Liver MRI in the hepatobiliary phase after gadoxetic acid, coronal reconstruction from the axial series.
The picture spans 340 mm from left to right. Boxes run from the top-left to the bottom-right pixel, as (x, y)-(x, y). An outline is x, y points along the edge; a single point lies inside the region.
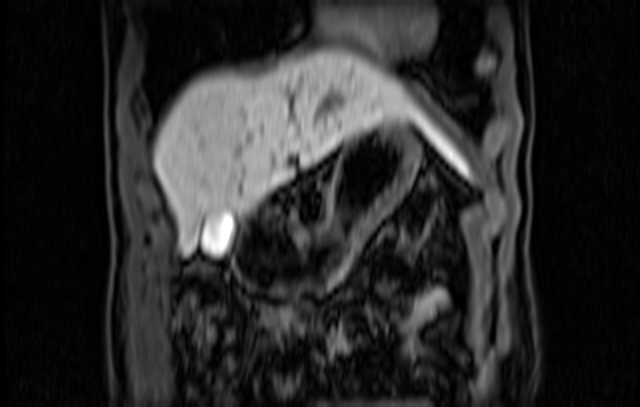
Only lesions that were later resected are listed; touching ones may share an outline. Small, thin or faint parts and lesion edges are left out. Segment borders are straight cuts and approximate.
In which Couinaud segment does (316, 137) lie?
Segment 3.
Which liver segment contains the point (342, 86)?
Segment 2.
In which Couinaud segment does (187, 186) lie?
Segment 5.
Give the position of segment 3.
Outline (299, 118) (387, 119) (387, 122) (357, 129) (354, 135) (339, 140) (316, 163) (301, 163) (296, 151) and outline (421, 118) (427, 120) (435, 134) (446, 141) (455, 156) (467, 165) (466, 174) (463, 174) (454, 163) (450, 162) (448, 157) (444, 156) (428, 131) (423, 129) (418, 122) (418, 119).
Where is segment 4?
Outline (288, 57) (309, 57) (309, 83) (299, 108) (289, 179) (281, 180) (252, 208) (221, 208) (218, 214) (213, 214) (208, 139) (212, 111) (208, 94) (210, 74) (269, 73).
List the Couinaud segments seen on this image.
Segments 2, 3, 4, 5 and 8.